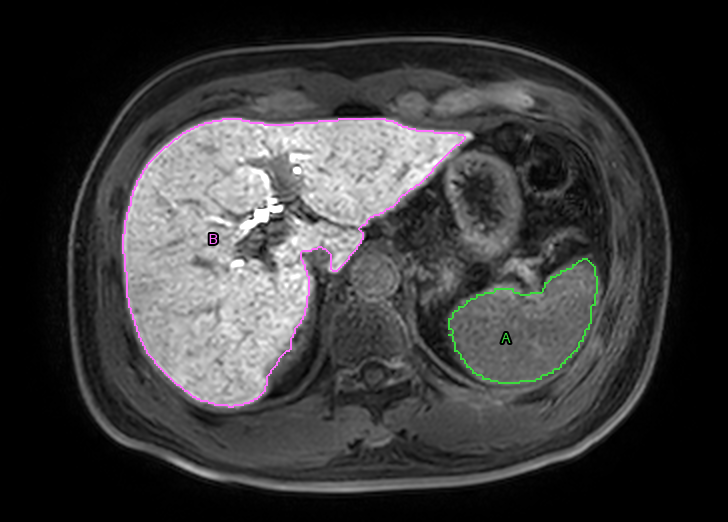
Gd-EOB-DTPA MRI, hepatobiliary phase, before liver resection, axial image, with lettered outlines.
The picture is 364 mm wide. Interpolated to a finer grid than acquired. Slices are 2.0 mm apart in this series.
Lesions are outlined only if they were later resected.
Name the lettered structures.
A: spleen
B: liver